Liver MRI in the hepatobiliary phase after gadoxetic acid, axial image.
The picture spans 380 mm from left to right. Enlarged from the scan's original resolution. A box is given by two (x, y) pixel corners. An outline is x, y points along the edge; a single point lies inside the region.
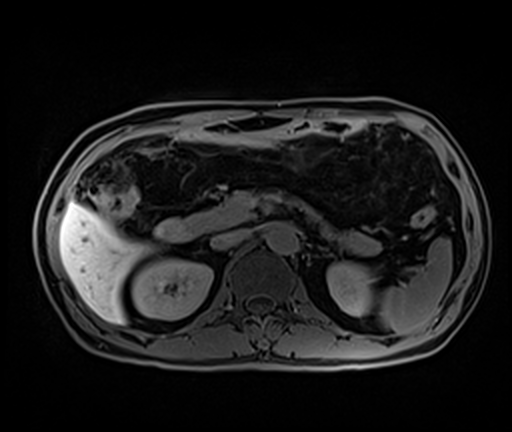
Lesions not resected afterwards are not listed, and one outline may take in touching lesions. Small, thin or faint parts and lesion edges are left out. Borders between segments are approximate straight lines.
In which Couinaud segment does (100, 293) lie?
Couinaud segment VI.
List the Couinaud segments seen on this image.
Couinaud segments V and VI.
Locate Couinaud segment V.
Outline (70, 204) (77, 204) (95, 214) (118, 238) (130, 244) (137, 244) (141, 248) (141, 255) (127, 271) (79, 279) (70, 277) (60, 251) (60, 228).